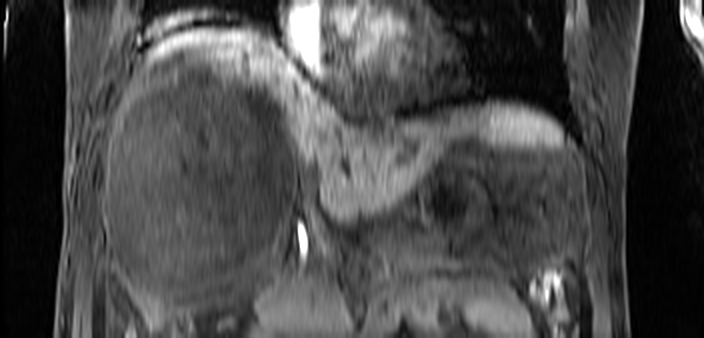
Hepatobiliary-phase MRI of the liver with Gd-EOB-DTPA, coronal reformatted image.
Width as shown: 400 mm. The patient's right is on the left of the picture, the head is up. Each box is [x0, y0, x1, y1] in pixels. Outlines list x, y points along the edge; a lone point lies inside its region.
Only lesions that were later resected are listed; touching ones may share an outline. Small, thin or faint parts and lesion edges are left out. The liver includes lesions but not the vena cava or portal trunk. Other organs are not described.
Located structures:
- Liver: outline 187,26 240,26 276,42 341,127 392,132 482,111 485,100 522,100 563,128 563,146 443,147 394,205 348,221 322,204 320,170 307,163 281,262 255,286 261,294 205,300 208,311 175,316 150,337 114,273 108,149 134,70 161,37
- Liver lesion: outline 174,48 270,74 303,157 283,252 269,254 252,284 191,305 150,337 104,217 124,117 144,93 144,70 and outline 129,322 134,322 135,323 135,331 137,334 137,337 122,337 122,334 126,333 128,331 128,323; longest diameter 167 mm here (largest piece); hypointense relative to the liver